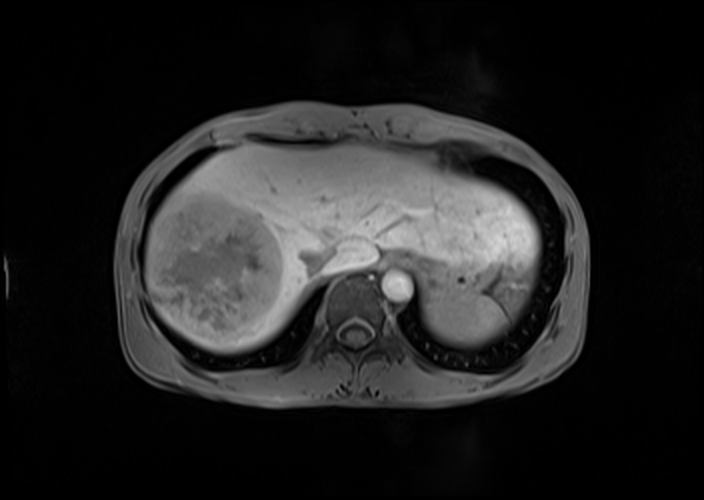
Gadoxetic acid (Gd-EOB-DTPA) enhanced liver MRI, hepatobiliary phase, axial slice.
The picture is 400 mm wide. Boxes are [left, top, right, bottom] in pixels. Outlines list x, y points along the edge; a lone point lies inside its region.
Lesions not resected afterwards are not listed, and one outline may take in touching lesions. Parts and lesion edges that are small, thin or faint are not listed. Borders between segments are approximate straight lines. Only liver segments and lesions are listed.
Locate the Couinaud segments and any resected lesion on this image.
S1 lies at [322, 238, 377, 273]. S2: outline 392,160 407,164 428,178 493,198 505,212 513,230 513,245 507,259 495,267 454,269 433,259 424,259 417,251 403,245 378,245 363,237 350,237 356,220. S4 lies at outline 248,148 298,152 357,148 381,154 391,163 355,220 349,237 336,239 244,151. S7 is seen at outline 182,186 305,252 307,277 297,301 279,327 239,351 216,351 182,335 158,315 148,297 146,260 150,234 162,206. S8 occupies outline 240,150 247,152 337,241 324,245 319,251 302,251 195,189 184,187 184,182 212,158. The liver lesion is seen at [156, 196, 279, 331], in S7, longest diameter 81 mm here, hypointense to the surrounding liver.